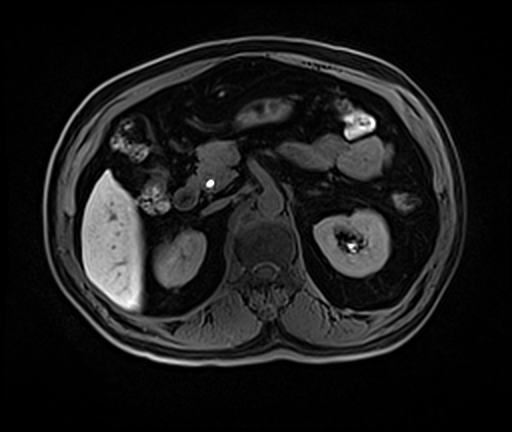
Hepatobiliary-phase MRI of the liver with Gd-EOB-DTPA, axial image.
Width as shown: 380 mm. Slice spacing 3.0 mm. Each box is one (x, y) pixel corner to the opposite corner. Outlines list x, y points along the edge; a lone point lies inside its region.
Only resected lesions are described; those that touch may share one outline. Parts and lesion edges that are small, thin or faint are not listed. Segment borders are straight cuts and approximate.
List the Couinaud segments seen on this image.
Segments 5 and 6.
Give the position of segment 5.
Outline 108,168 111,168 115,181 137,200 141,255 82,263 84,204 90,190.
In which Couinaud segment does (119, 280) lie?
Segment 6.